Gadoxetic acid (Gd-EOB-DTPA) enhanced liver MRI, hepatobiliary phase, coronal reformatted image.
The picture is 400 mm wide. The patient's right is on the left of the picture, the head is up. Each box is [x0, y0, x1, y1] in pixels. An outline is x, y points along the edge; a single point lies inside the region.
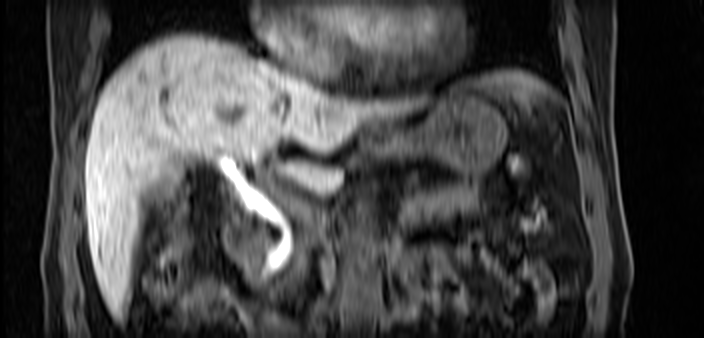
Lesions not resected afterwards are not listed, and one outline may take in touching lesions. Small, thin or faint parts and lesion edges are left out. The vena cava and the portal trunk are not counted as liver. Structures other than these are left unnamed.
{"liver": "outline 165,32 212,32 321,95 421,104 396,115 365,115 351,141 329,157 314,157 294,136 264,152 165,152 181,172 139,202 133,294 123,320 115,321 86,236 86,143 114,70 and box [272, 164, 343, 194]"}
No lesion that was later resected is cut by this slice.